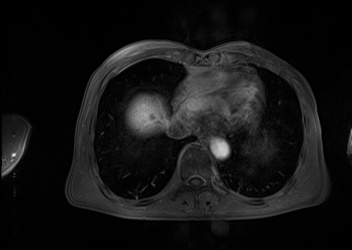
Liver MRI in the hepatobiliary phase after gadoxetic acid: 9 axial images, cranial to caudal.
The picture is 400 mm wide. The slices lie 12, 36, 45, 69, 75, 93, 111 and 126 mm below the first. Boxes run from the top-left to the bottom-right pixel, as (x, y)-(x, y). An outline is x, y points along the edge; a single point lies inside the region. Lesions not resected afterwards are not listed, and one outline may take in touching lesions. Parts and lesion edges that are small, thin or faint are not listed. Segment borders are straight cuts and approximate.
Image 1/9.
Shows segment VIII.
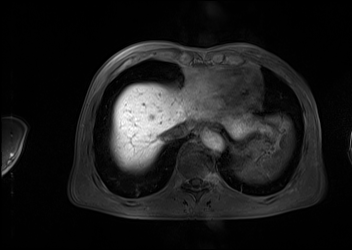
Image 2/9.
Shows segments II, IV, VII and VIII. Hepatic lesion 2 at (149, 109)-(154, 114), lying in segment VIII, 7 mm across on this slice.
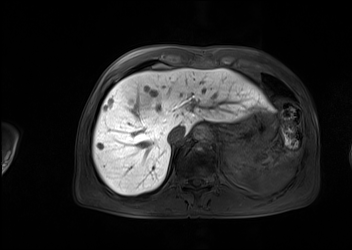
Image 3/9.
Shows segments I, II, IV, VII and VIII.
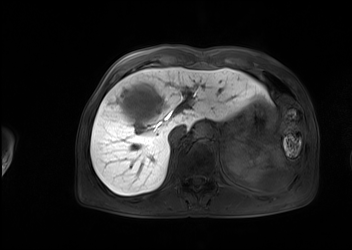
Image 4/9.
Shows segments I, II, IV, VII and VIII. Hepatic lesion 1 at (120, 82)-(167, 121), located in segment VIII, partly also segment IV, 55 mm across on this slice, darker than the surrounding parenchyma.
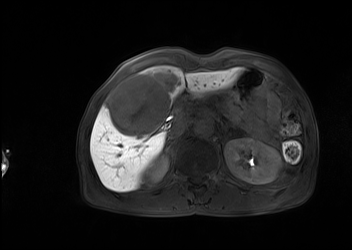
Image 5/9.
Shows segments III, IV, V and VI. Hepatic lesion 1 at (103, 68)-(181, 138), located in segment V with extension into segment IV, longest diameter 95 mm here, hypointense to the surrounding liver.
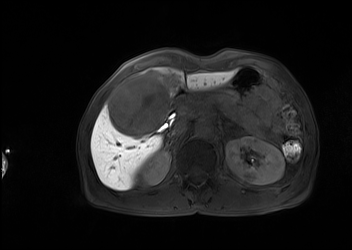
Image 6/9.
Shows segments III, IV, V and VI. Hepatic lesion 1 at (108, 69)-(180, 139), in segment V, partly also segment IV, 95 mm across on this slice, hypointense relative to the liver.
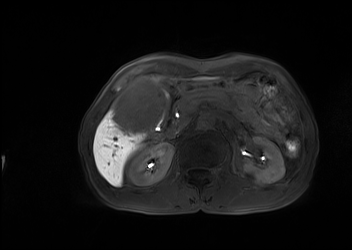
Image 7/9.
Shows segments IV, V and VI. Hepatic lesion 1 at (112, 79)-(166, 134), in segment V, partly also segment IV, measuring 68 mm on this slice, hypointense to the surrounding liver.
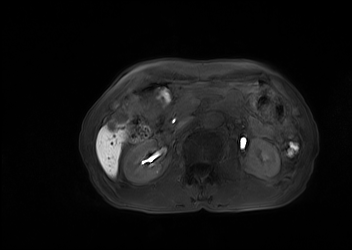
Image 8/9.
Shows the liver. Hepatic lesion 1 at (108, 110)-(129, 131), measuring 29 mm on this slice, hypointense to the surrounding liver.
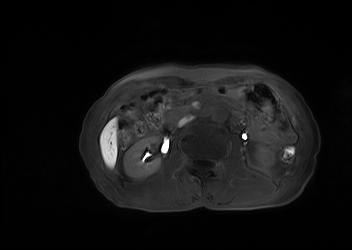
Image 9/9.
Shows the liver.
Summary: hepatic lesion 1 in segment V, extending into segment IV, up to 97 mm across; hepatic lesion 2 in segment VIII, up to 7 mm across; later resected.